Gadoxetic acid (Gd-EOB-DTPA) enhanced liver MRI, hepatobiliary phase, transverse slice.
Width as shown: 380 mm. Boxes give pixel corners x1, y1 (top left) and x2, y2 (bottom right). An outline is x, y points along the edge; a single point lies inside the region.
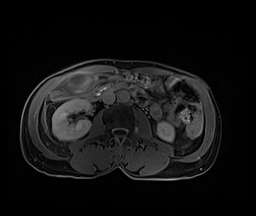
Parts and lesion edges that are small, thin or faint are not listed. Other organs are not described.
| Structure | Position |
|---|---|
| right paraspinal muscle group (erector spinae) | outline 86,145 93,145 95,149 101,147 103,150 105,146 115,147 111,162 102,169 93,162 95,170 92,173 84,173 73,168 70,163 71,158 75,153 81,153 |
| left paraspinal muscle group (erector spinae) | outline 128,147 134,148 135,152 138,149 145,152 147,147 153,148 163,152 169,161 155,173 141,175 140,170 145,167 144,164 134,171 126,167 128,163 124,161 124,152 |